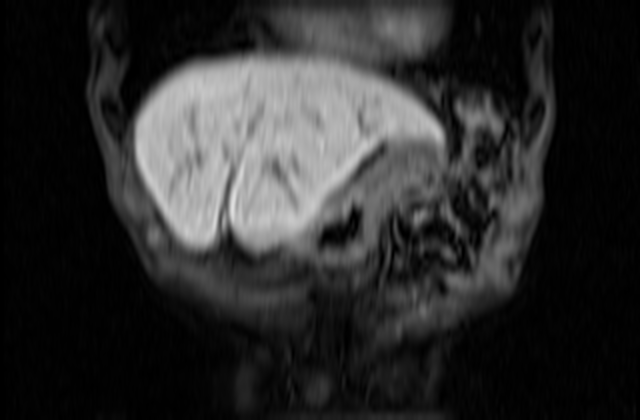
Gd-EOB-DTPA MRI, hepatobiliary phase, before liver resection, coronal reconstruction from the axial series.
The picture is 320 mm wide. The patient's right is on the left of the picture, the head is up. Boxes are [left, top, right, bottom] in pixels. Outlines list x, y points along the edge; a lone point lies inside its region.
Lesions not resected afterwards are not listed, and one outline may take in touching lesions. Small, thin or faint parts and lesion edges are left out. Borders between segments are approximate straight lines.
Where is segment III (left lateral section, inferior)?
Outline 263,111 436,112 445,138 442,146 379,146 355,169 353,180 335,190 323,215 307,225 311,236 305,237 302,244 271,244 268,251 243,251 228,222 230,183.
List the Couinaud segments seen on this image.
Segments II, III and IV.
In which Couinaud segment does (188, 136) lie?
Segment IV (left medial section).